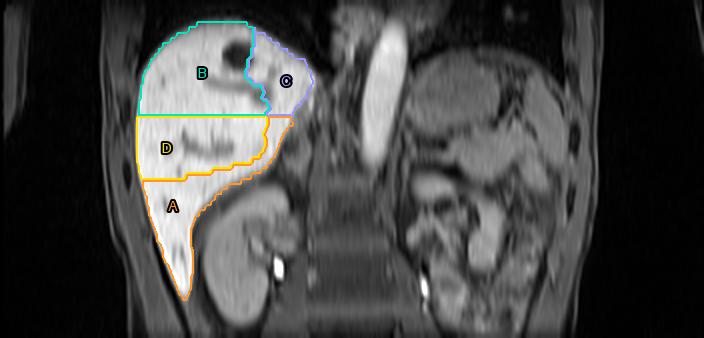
Liver MRI in the hepatobiliary phase after gadoxetic acid, coronal reconstruction from the axial series, with regions outlined and lettered.
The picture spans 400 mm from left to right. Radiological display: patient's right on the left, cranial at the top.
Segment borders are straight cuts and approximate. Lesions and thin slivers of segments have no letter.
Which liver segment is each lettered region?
A: S6
B: S8
C: S7
D: S5